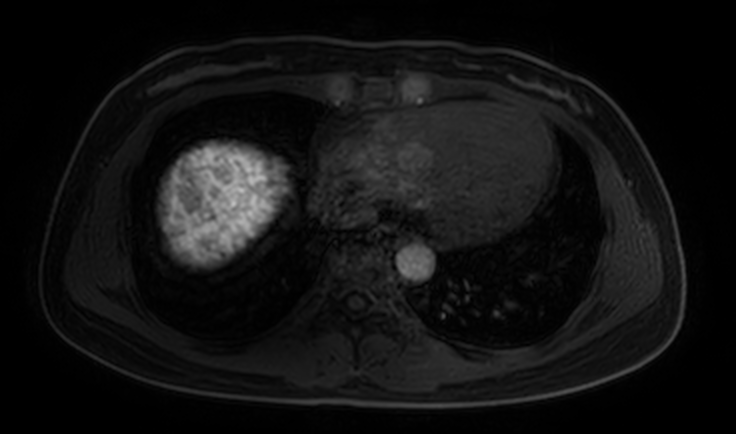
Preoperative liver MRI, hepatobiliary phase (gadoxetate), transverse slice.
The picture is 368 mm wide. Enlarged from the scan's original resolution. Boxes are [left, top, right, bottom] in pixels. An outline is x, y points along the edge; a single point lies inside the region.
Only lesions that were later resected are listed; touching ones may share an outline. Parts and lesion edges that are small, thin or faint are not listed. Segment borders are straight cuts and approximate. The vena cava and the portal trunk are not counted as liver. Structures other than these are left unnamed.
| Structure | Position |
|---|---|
| liver | [158, 144, 285, 267] |
No resected lesion lies on this slice.